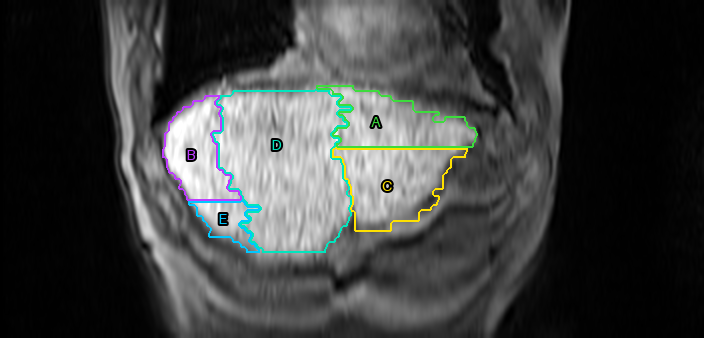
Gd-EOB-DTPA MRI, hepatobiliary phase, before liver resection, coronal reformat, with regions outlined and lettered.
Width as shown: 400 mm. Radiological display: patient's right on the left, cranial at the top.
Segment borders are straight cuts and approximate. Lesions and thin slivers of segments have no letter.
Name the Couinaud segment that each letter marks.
A: Couinaud segment II
B: Couinaud segment VIII
C: Couinaud segment III
D: Couinaud segment IV
E: Couinaud segment V